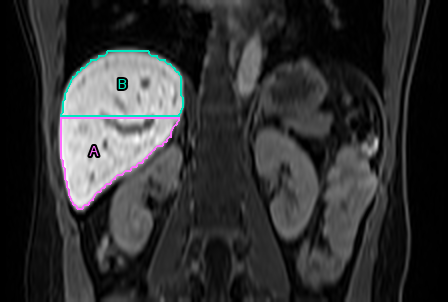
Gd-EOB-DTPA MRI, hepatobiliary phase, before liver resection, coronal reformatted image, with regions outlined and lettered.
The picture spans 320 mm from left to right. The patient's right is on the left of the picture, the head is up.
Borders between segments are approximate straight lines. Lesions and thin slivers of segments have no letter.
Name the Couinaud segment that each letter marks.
A: Couinaud segment VI
B: Couinaud segment VII